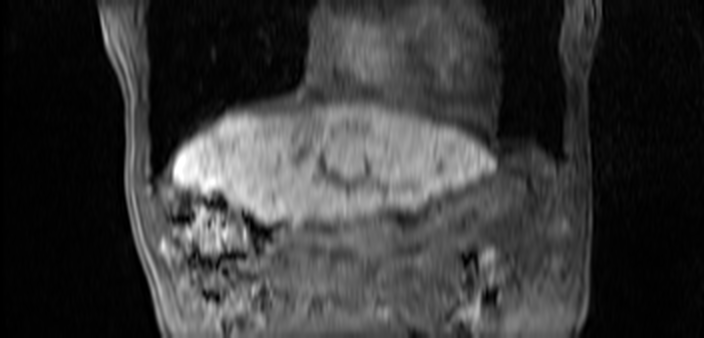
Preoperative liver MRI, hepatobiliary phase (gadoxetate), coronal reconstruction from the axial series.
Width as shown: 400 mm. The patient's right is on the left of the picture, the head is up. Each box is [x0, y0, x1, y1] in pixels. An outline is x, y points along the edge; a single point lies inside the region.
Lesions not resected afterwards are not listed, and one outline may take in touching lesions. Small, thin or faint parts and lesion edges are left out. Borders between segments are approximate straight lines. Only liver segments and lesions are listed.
{"segment II": "outline 316,106 390,106 393,111 426,111 430,121 450,121 453,127 462,127 471,137 478,137 487,152 312,152 312,128 318,125", "segment III": "outline 303,153 490,153 499,162 484,179 470,179 468,189 431,194 420,216 406,205 381,205 388,216 291,226 288,221 255,221 250,210 230,209 224,199 228,180 272,174 275,164", "segment IV": "outline 305,106 317,112 311,152 275,163 272,173 239,173 227,180 223,194 192,194 172,183 178,149 195,127 243,111 302,111"}
No lesion that was later resected is cut by this slice.